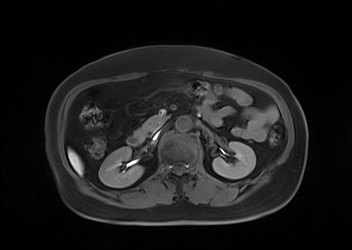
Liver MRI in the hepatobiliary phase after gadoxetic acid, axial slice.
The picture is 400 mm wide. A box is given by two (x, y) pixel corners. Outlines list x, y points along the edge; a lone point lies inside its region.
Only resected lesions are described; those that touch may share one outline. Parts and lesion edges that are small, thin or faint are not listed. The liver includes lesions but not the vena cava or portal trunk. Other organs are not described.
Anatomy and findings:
- Liver: outline (69, 151) (73, 152) (76, 155) (76, 156) (77, 157) (77, 158) (81, 165) (82, 170) (81, 171) (81, 173) (80, 174) (74, 168) (74, 167) (73, 166) (73, 165) (69, 158) (69, 155) (68, 154)
- Right paraspinal musculature: (120, 181)-(175, 206)
- Left paraspinal musculature: (183, 179)-(237, 206)